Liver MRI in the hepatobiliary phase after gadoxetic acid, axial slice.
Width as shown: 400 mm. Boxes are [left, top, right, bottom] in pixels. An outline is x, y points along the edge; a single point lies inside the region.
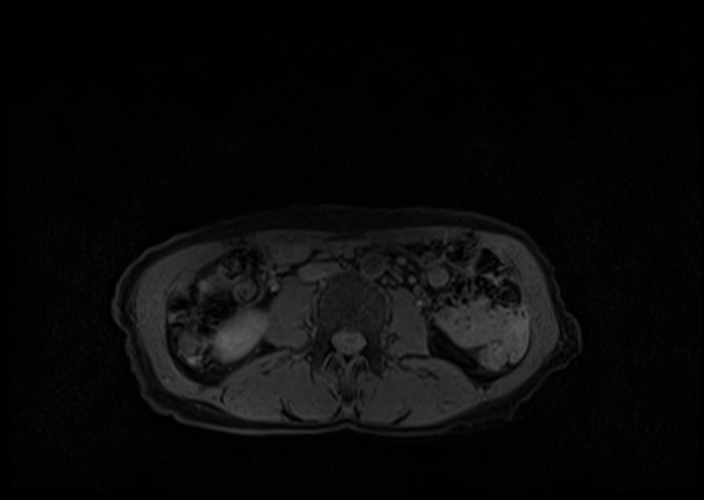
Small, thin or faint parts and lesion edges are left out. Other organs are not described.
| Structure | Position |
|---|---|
| right paraspinal muscle group (erector spinae) | [222, 366, 339, 419] |
| left paraspinal muscle group (erector spinae) | [354, 372, 471, 421] |